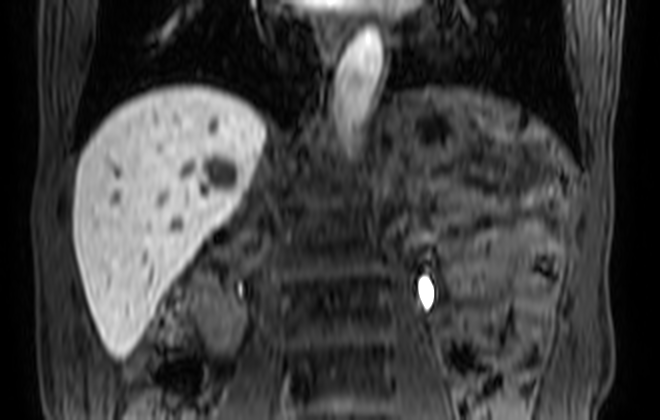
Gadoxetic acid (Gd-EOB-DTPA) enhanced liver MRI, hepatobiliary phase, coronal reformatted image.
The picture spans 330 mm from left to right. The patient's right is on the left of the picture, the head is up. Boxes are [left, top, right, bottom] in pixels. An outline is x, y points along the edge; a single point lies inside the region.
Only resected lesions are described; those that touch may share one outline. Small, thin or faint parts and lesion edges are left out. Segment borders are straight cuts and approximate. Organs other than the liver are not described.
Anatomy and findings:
- Segment VI: (132, 237)
- Segment VII: (186, 132)
- Liver lesion: [202, 156, 239, 191]; lying in segment VII with extension into segment VI; longest diameter 24 mm here; hypointense relative to the liver